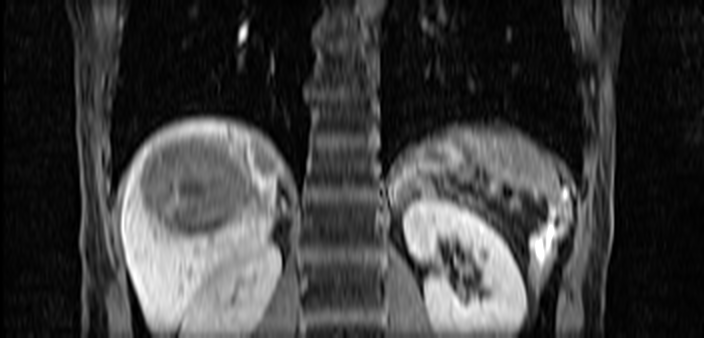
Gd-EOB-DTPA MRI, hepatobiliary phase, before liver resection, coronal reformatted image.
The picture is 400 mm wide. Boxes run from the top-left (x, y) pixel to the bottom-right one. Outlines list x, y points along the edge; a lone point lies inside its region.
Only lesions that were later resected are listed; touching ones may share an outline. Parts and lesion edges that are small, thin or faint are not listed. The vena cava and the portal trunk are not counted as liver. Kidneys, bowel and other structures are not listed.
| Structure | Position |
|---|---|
| liver | (122, 121) to (281, 337) |
| spleen | (454, 132) to (557, 189) |
| liver lesion | (138, 132) to (279, 237); 84 mm across on this slice; hypointense relative to the liver |